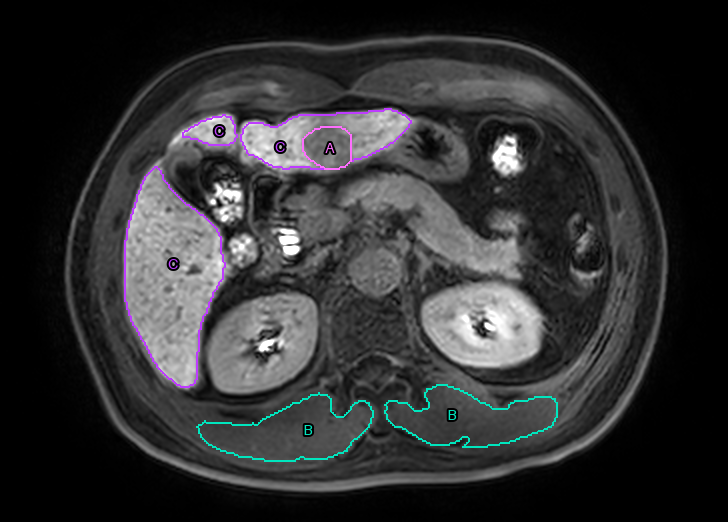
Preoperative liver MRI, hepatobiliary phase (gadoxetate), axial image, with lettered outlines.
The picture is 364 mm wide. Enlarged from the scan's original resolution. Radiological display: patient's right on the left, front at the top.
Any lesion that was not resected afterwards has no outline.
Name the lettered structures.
A: lesion (later resected)
B: paraspinal muscle group
C: liver